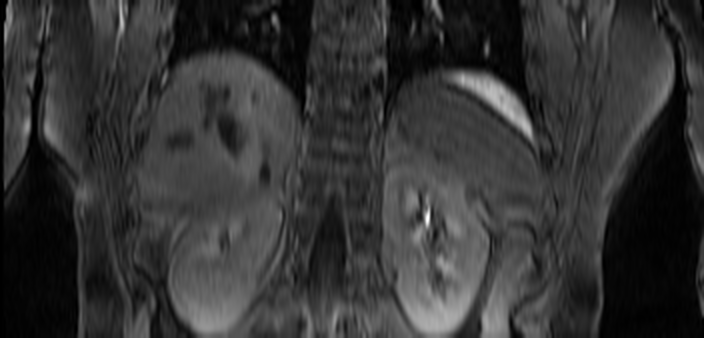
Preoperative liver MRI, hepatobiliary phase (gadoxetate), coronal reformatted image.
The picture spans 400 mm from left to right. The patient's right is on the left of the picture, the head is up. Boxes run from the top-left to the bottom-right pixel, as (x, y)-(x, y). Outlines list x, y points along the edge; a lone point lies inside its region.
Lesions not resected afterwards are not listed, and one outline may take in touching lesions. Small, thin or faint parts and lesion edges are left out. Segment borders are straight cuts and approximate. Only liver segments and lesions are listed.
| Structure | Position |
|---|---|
| segment II | outline (455, 74) (486, 74) (489, 79) (496, 79) (503, 90) (508, 90) (515, 96) (517, 104) (527, 117) (529, 130) (519, 131) (512, 120) (506, 120) (482, 94) (469, 89) (466, 83) (460, 83) (460, 80) (454, 77) |
| segment VI | (138, 143)-(297, 226) |
| segment VII | (146, 58)-(299, 142) |
| lesion | (140, 58)-(297, 226); located in segments VI and VII; 110 mm across on this slice |